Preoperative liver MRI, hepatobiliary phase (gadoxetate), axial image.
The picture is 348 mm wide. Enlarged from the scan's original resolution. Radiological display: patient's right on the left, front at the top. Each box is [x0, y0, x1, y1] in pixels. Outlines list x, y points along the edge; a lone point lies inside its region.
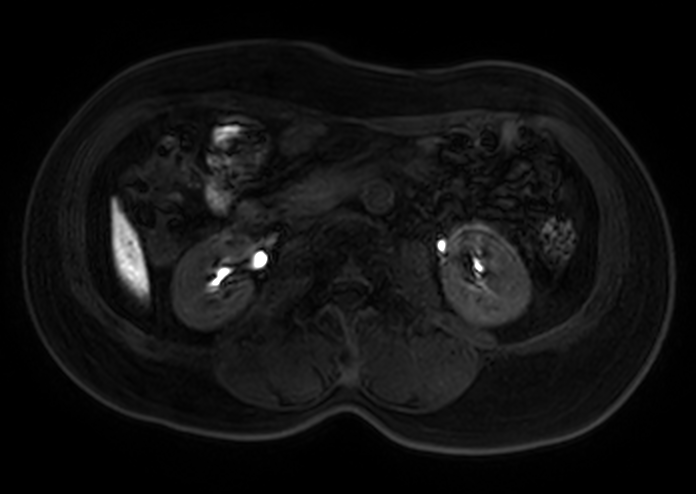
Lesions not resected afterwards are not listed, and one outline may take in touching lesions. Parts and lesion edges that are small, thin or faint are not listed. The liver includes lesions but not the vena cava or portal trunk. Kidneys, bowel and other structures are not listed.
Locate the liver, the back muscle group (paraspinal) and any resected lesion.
The liver is seen at outline 114,196 117,198 119,209 137,228 139,234 139,243 149,276 145,288 145,297 149,307 138,303 126,291 114,271 112,263. The right back muscle group (paraspinal) is seen at outline 270,324 277,324 292,340 321,336 337,348 327,389 307,405 276,405 273,409 252,405 230,393 214,375 224,350 245,342. The left back muscle group (paraspinal) is seen at outline 374,322 386,334 406,340 417,340 427,324 446,338 469,344 477,354 477,377 457,399 435,409 380,397 372,389 368,364 360,357 366,328.
No resected lesion lies on this slice.